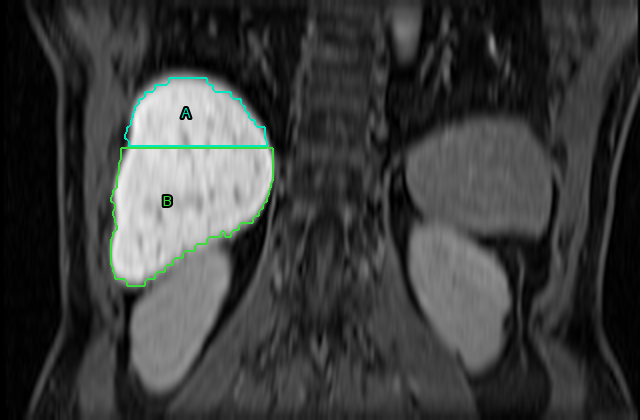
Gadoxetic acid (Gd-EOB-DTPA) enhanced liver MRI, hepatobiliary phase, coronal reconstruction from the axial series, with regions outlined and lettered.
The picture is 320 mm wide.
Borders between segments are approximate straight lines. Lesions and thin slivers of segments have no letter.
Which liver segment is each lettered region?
A: Couinaud segment VII
B: Couinaud segment VI